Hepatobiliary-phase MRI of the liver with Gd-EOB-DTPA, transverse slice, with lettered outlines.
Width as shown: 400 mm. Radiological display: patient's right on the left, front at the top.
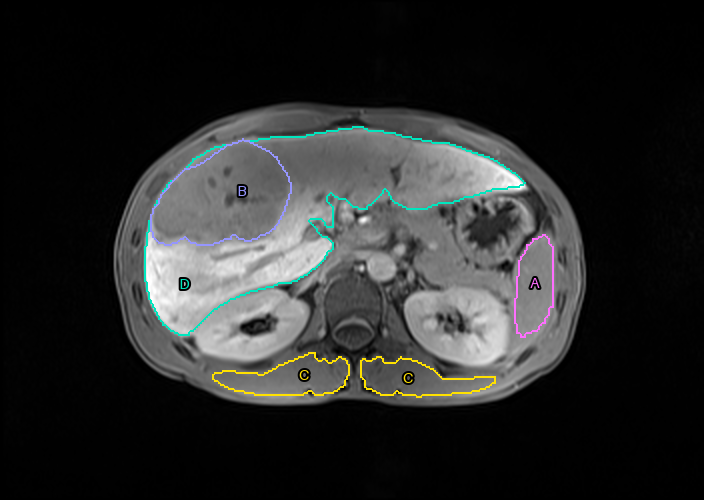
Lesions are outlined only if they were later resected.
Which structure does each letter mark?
A: spleen
B: focal liver lesion (later resected)
C: paraspinal muscle group (erector spinae)
D: liver